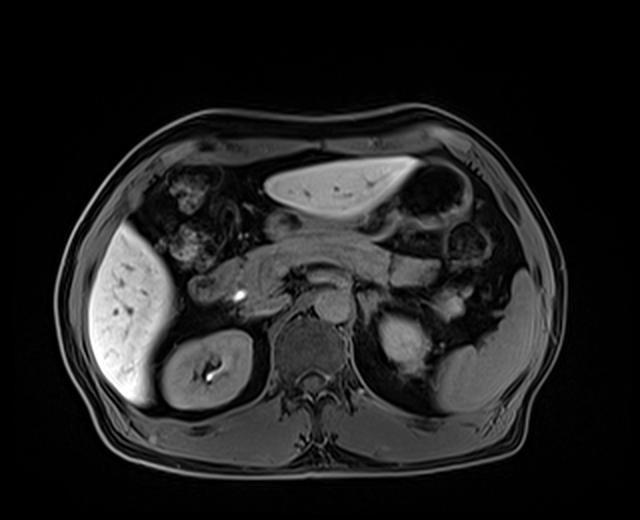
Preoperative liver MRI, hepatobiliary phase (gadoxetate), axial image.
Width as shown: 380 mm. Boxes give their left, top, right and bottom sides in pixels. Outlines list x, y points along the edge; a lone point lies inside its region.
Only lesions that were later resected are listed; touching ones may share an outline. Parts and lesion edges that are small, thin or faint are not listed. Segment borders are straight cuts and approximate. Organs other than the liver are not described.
Anatomy and findings:
- Segment III (left lateral section, inferior): (346, 187)
- Segment V (right anterior section, inferior): (133, 276)
- Segment VI (right posterior section, inferior): (123, 340)